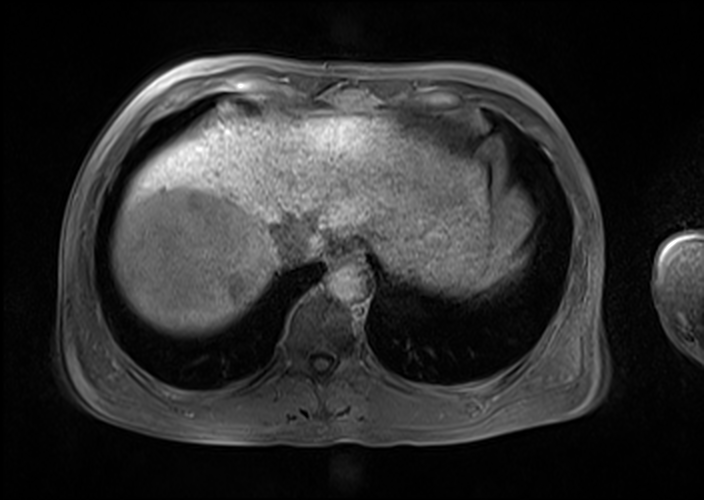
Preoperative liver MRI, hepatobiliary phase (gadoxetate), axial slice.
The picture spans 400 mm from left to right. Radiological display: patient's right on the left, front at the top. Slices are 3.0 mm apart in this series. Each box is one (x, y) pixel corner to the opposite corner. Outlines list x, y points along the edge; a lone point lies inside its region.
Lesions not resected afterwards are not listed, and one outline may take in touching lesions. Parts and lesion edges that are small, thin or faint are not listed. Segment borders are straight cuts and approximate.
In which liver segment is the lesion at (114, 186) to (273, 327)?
S7.
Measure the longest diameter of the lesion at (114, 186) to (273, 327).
About 88 mm.
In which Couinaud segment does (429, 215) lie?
S2.
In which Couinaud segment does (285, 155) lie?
S4.
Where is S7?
Outline 160,154 165,154 253,214 269,228 273,238 275,265 267,285 249,307 227,325 193,333 164,329 136,309 136,304 126,297 118,281 114,261 118,220 136,180.
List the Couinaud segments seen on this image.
S1, S2, S4, S7 and S8.
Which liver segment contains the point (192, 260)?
S7.
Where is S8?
Outline 212,128 283,212 285,217 279,223 268,227 253,213 166,155 168,148.